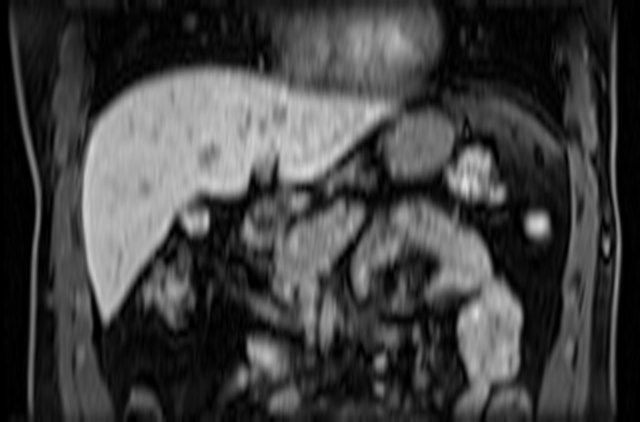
Gd-EOB-DTPA MRI, hepatobiliary phase, before liver resection, coronal reformat.
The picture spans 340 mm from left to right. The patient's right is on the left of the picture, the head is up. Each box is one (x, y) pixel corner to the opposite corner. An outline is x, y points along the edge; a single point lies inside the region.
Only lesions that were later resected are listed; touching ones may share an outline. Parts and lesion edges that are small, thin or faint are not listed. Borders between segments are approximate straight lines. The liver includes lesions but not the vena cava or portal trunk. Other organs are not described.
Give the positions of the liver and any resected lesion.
The liver is seen at outline 209,66 266,79 285,92 308,92 311,99 392,99 393,110 369,124 316,177 283,177 280,159 271,157 268,164 251,166 244,190 231,190 228,197 224,190 197,190 173,212 117,308 103,315 88,268 82,215 94,126 123,92 145,79 206,73.
This slice passes through no resected lesion.